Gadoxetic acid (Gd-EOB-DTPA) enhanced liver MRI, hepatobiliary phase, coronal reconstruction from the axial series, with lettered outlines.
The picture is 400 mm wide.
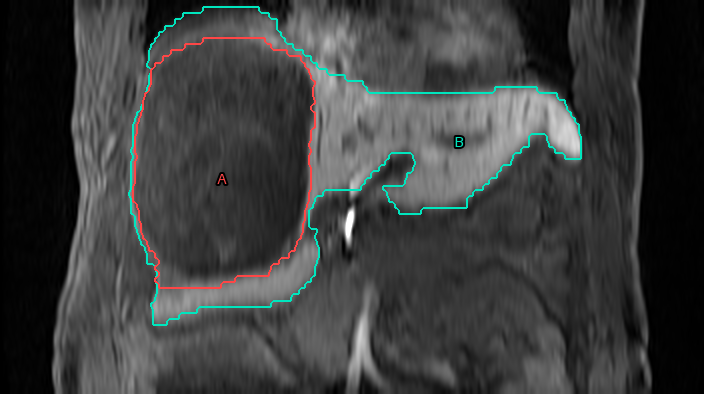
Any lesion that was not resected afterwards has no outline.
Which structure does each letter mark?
A: liver lesion (later resected)
B: liver